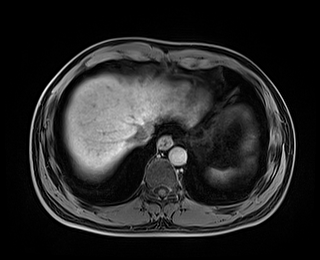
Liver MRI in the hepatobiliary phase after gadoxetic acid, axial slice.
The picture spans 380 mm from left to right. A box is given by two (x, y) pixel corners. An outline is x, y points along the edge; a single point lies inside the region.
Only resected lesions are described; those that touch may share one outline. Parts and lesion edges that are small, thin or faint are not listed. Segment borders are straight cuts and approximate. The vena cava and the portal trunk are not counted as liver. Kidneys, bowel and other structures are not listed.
On this slice:
- Liver: (65, 75)-(167, 177)
- Spleen: (210, 168)-(234, 179)
No lesion that was later resected is cut by this slice.